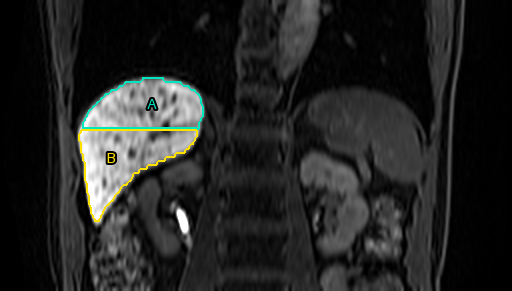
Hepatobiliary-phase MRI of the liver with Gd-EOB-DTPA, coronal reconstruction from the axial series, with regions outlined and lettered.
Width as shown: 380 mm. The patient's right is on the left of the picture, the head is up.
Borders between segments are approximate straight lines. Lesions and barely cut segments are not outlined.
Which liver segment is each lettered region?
A: S7
B: S6